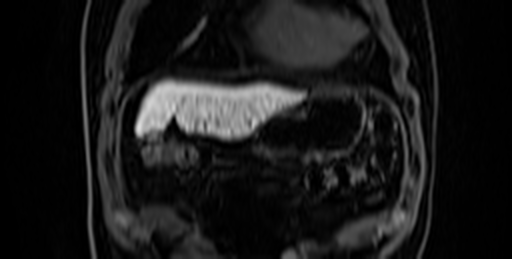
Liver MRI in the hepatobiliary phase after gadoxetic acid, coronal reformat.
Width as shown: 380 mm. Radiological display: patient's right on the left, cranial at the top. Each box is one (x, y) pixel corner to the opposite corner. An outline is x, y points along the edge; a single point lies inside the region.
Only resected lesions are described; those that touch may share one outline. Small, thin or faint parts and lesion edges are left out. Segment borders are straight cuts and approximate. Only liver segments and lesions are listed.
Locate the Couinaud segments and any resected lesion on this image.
Segment 2: outline 180,81 192,81 195,85 230,85 233,89 237,85 278,85 281,89 292,89 295,93 300,93 301,95 300,96 176,96. Segment 3 lies at outline 176,97 299,97 299,99 295,104 287,104 279,112 273,112 271,116 261,120 246,137 232,137 230,141 227,141 225,137 215,137 213,133 187,133 176,120 174,112. Segment 4 is seen at outline 159,81 179,81 173,102 175,116 167,122 165,128 159,128 156,133 137,133 136,122 140,106 152,86.